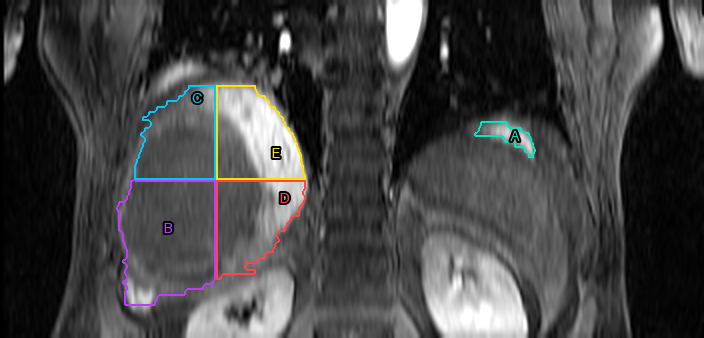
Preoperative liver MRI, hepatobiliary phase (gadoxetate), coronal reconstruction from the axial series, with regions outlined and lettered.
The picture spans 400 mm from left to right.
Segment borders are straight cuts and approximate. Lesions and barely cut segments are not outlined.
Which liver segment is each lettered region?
A: S2
B: S5
C: S8
D: S6
E: S7